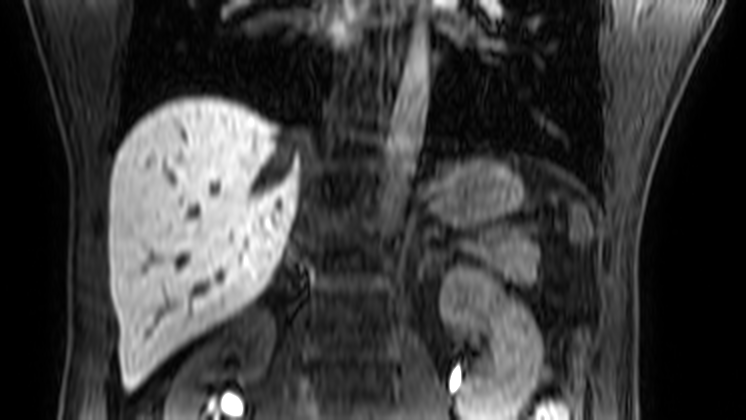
Hepatobiliary-phase MRI of the liver with Gd-EOB-DTPA, coronal reformat.
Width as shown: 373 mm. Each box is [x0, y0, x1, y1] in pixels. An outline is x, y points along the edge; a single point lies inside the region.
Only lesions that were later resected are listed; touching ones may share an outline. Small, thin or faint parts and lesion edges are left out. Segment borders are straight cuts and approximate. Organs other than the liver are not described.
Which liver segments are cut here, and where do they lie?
Couinaud segment V lies at (174, 275). Couinaud segment VII lies at (292, 175). Couinaud segment VIII: (195, 153).